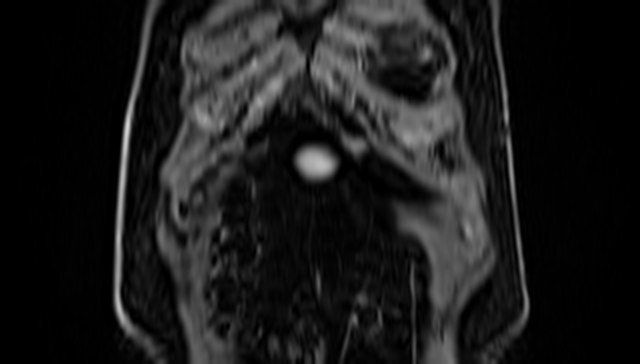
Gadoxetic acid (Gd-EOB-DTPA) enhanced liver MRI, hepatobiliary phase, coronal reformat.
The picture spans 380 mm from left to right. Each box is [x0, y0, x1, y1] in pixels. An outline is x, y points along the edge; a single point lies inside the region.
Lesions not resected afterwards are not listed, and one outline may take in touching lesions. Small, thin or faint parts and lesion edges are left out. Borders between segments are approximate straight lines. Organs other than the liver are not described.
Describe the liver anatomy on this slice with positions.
Segment III (left lateral section, inferior): [292, 147, 341, 181].